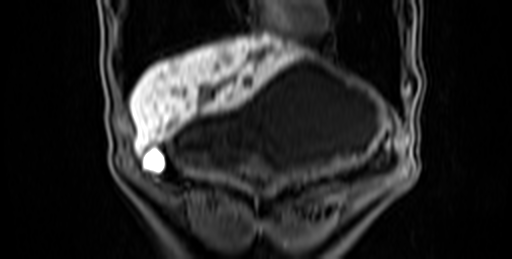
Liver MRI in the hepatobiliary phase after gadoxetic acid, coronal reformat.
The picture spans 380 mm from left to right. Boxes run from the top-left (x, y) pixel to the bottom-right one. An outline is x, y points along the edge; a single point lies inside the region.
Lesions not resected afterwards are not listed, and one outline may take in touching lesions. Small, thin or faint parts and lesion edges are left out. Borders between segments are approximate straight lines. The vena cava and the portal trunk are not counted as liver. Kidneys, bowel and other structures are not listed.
{"liver": "outline 215,36 292,36 307,49 315,49 317,59 284,64 267,78 266,88 259,88 239,108 195,112 185,124 154,137 153,144 139,153 132,144 136,122 130,120 134,114 128,108 128,98 140,87 136,83 140,74 152,69 154,61 196,49"}
No lesion that was later resected is cut by this slice.